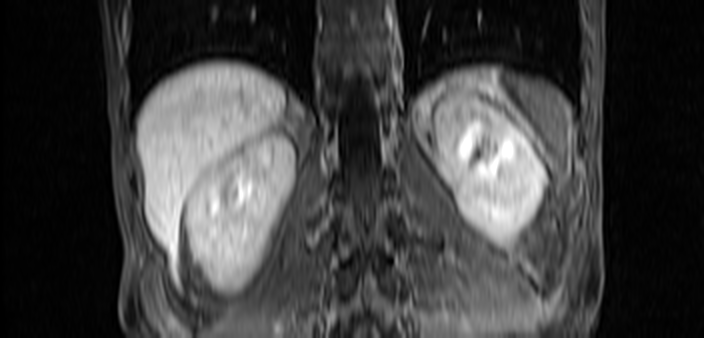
Gadoxetic acid (Gd-EOB-DTPA) enhanced liver MRI, hepatobiliary phase, coronal reformatted image.
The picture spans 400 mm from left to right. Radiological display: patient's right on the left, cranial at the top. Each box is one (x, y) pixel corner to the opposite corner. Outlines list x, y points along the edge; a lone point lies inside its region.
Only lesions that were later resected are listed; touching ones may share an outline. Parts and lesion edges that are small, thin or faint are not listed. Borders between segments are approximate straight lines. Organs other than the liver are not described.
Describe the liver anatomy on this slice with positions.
Segment 6 is seen at outline 138,132 253,132 252,136 243,136 234,152 225,152 212,168 193,180 192,189 185,191 177,239 179,289 174,289 166,249 154,236 146,215 146,180 136,146. Segment 7 lies at outline 203,58 244,58 263,74 274,74 283,85 285,96 275,125 265,126 262,131 137,131 136,117 152,85 160,85 167,74 184,69 187,63 200,63.
No lesion that was later resected is cut by this slice.